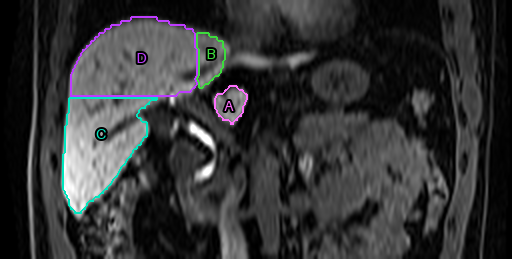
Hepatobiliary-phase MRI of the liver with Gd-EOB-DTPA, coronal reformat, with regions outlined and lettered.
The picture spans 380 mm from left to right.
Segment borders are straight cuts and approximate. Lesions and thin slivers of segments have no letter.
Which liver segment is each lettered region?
A: segment 1
B: segment 4
C: segment 5
D: segment 8